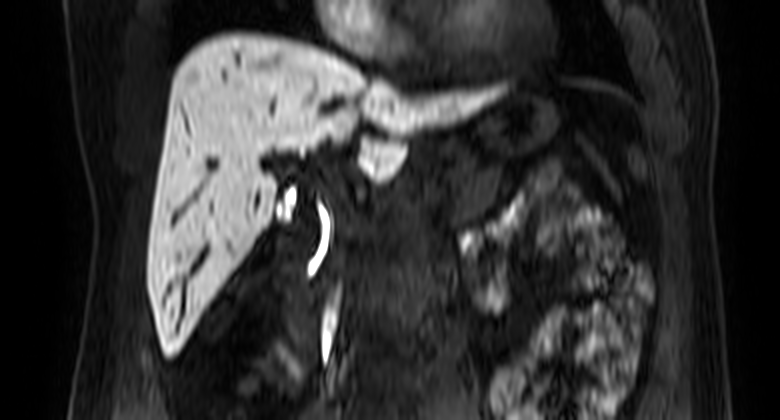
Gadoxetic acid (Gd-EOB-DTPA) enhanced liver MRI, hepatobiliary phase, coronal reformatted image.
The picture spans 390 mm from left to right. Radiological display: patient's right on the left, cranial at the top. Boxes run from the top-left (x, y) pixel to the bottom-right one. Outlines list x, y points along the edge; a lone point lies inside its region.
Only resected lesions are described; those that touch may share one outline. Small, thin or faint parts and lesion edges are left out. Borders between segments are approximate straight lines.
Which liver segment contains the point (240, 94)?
Segment VIII.
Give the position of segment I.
Outline 367,140 373,144 407,145 403,157 405,162 388,183 373,183 356,162 356,157 360,154 358,149 362,148.
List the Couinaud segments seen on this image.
Segments I, II, V and VIII.
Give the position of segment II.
Outline 326,52 362,72 361,80 382,80 411,96 442,96 447,88 511,90 492,103 481,103 468,119 423,127 404,139 389,139 396,129 379,127 372,119 357,119 346,135 326,135.